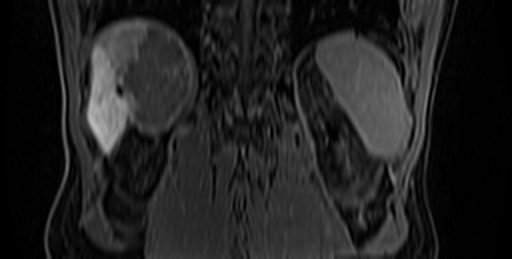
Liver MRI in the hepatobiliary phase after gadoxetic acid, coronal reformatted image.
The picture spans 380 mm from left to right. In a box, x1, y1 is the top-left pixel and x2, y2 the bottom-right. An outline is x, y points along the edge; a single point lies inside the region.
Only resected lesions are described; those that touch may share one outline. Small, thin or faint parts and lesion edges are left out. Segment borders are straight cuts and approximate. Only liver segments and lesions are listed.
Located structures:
- Segment VI: outline 91,81 193,83 185,94 189,99 177,102 181,108 173,124 141,133 128,117 119,140 107,149 98,144 100,138 90,132 86,120 94,91
- Segment VII: outline 117,20 154,20 162,28 170,28 169,35 180,40 183,47 191,53 191,71 195,74 195,79 94,80 90,53 96,47 96,41 102,39 104,29 115,24
- Hepatic lesion: outline 129,20 152,20 142,32 178,40 195,74 171,124 150,133 140,132 128,102 118,99 132,90 112,63 122,57 102,39 129,32; lying in segment VII with extension into segment VI; 86 mm across on this slice; darker than the surrounding parenchyma